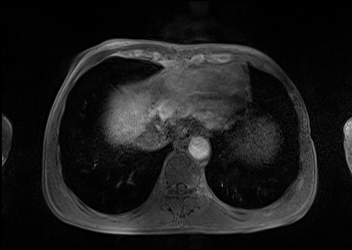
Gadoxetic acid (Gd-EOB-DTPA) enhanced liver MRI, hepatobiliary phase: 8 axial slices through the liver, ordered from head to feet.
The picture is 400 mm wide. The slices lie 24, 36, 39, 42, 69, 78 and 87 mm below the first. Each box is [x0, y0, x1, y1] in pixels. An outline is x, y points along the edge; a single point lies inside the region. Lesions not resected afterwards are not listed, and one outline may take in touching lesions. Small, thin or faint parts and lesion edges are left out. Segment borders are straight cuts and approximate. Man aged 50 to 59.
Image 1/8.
Seen here: segments II, IV and VIII.
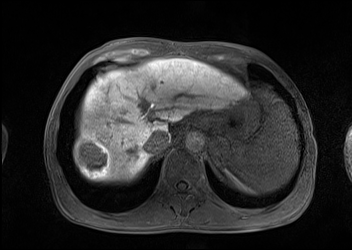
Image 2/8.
Seen here: segments I, II, IV, VII and VIII. Focal liver lesion at [73, 133, 112, 179], lying in segments VII and VIII, longest diameter 57 mm here.
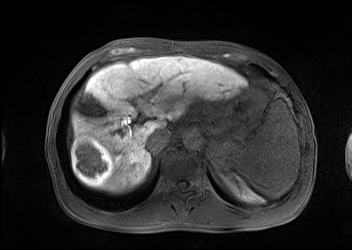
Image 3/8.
Seen here: segments I, III, IV, VII and VIII. Focal liver lesion at [71, 133, 112, 186], located in segments VII and VIII, 64 mm across on this slice.
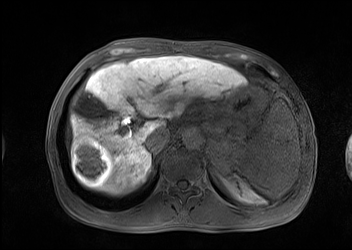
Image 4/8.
Seen here: segments I, III, IV, VII and VIII. Focal liver lesion at [70, 133, 112, 187], lying in segments VII and VIII, measuring 64 mm on this slice.
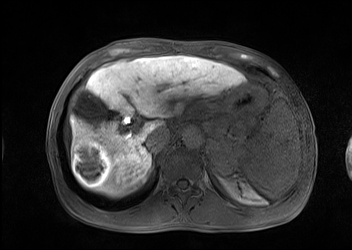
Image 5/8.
Seen here: segments I, III, IV, VII and VIII. Focal liver lesion at [71, 137, 112, 188], located in segment VII, partly also segment VIII, 60 mm across on this slice.
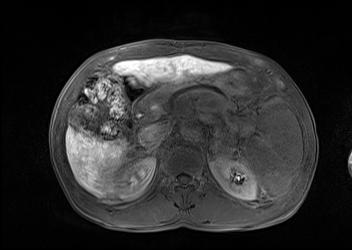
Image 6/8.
Seen here: segments III, V and VI.
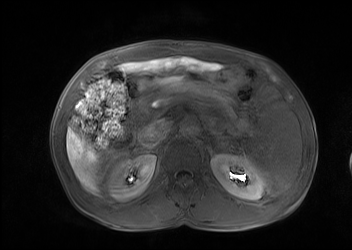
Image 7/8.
Seen here: segments III, V and VI.
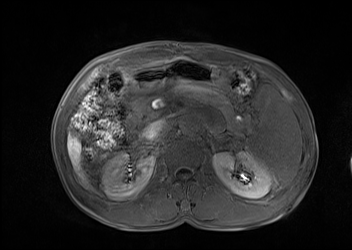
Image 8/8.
Seen here: the liver.
Summary: focal liver lesion in segments VI, VII and VIII, up to 64 mm across; later resected. Histology of the resected specimen: hepatocellular carcinoma. Pathology of the surrounding liver: fibrosis or cirrhosis.